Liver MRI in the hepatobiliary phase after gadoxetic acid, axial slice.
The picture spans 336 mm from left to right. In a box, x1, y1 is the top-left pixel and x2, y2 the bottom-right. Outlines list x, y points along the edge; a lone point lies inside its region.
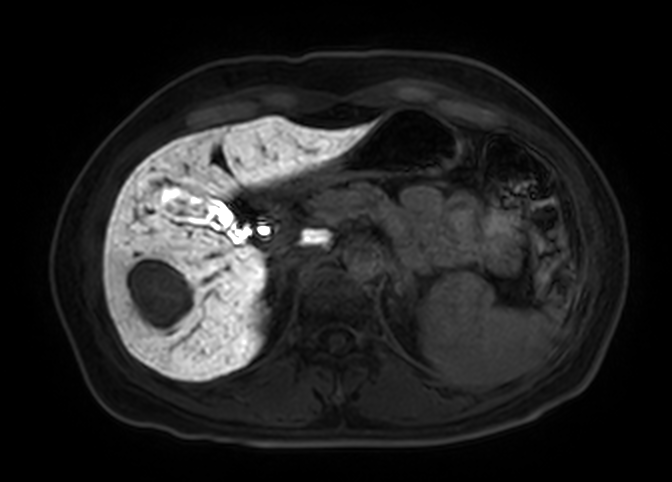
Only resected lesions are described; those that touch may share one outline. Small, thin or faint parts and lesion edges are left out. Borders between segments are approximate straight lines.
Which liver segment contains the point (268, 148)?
S3.
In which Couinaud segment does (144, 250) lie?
S5.
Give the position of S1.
x1=302 y1=228 x2=329 y2=245.
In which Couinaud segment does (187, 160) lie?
S4.
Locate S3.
x1=220 y1=116 x2=367 y2=183.
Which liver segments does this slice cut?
S1, S3, S4, S5 and S6.
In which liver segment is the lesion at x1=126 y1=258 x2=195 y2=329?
S5 and S6.
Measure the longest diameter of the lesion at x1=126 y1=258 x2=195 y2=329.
About 39 mm.
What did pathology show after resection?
Hepatocellular carcinoma.